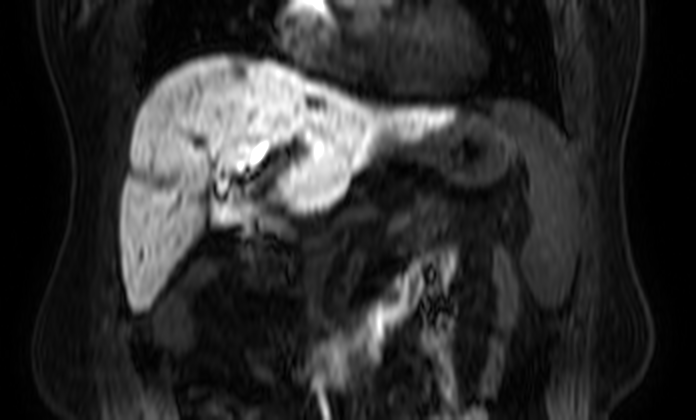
Liver MRI in the hepatobiliary phase after gadoxetic acid, coronal reformatted image.
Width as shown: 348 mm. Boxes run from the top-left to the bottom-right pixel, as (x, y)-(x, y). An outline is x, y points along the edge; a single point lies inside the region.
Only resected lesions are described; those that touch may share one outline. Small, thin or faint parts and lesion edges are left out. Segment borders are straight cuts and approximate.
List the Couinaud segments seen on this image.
Segments I, II, III, IV, V and VIII.
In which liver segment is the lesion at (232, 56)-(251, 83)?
Segment IV.
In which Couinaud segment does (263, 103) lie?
Segment IV.
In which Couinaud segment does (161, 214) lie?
Segment V.
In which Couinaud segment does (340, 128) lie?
Segment II.